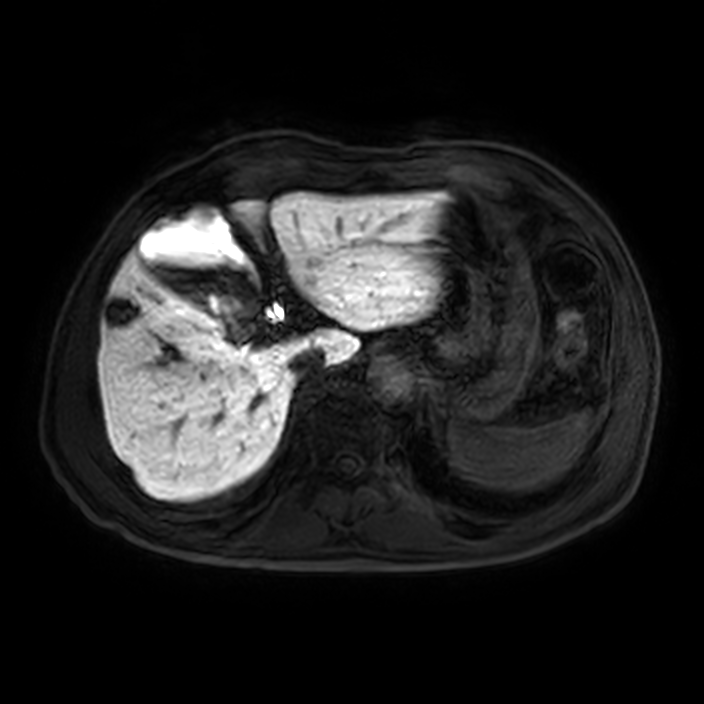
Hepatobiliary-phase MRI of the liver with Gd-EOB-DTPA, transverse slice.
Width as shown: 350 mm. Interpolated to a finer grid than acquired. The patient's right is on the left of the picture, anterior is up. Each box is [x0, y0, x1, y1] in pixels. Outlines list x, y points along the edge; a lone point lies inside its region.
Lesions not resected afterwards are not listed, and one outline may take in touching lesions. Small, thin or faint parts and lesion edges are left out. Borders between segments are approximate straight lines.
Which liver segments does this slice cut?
Segments 1, 3, 4, 5 and 6.
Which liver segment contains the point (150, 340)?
Segment 5.
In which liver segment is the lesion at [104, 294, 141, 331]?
Segment 5.
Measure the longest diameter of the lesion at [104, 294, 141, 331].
About 19 mm.
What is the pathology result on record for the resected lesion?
Hepatocellular carcinoma.